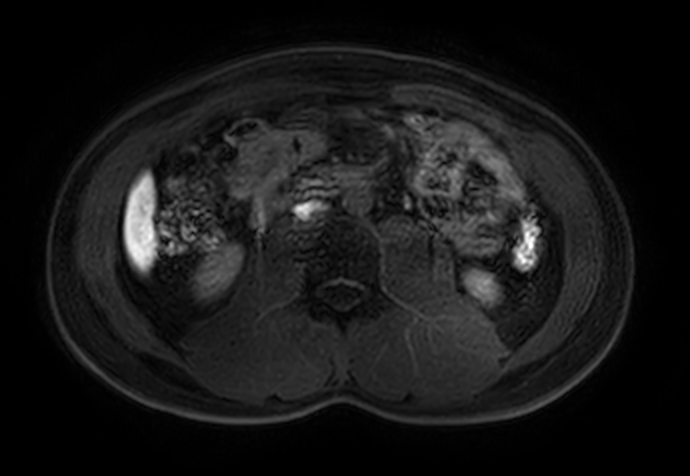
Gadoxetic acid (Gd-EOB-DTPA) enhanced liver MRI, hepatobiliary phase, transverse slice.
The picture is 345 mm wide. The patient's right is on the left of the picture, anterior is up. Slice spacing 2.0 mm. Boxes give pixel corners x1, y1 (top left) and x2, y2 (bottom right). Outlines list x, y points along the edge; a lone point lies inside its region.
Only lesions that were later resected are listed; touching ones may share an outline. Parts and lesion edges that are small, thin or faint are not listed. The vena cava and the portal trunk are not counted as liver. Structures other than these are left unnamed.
The liver lies at outline 144,176 149,176 153,184 153,257 149,265 140,267 126,243 126,210 132,190. Right paraspinal muscle group (erector spinae): outline 290,314 303,314 314,326 323,326 329,332 333,357 325,379 315,389 297,397 282,397 272,391 267,397 244,399 214,389 196,373 192,358 200,350 237,340 260,324. Left paraspinal muscle group (erector spinae): outline 398,314 417,314 426,324 443,330 454,340 491,350 499,358 495,371 481,387 447,399 414,395 413,389 408,389 401,399 378,397 354,375 350,352 360,334.
No resected lesion lies on this slice.